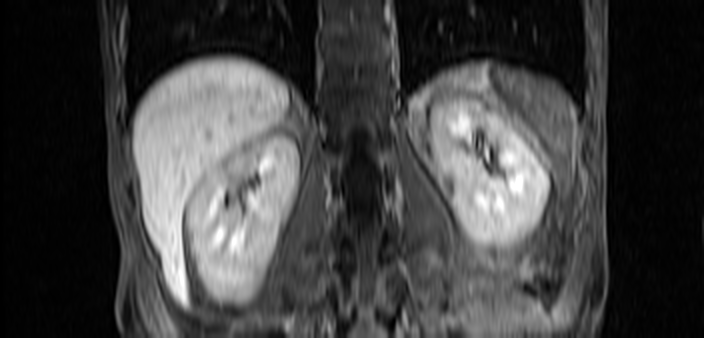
Gadoxetic acid (Gd-EOB-DTPA) enhanced liver MRI, hepatobiliary phase, coronal reformatted image.
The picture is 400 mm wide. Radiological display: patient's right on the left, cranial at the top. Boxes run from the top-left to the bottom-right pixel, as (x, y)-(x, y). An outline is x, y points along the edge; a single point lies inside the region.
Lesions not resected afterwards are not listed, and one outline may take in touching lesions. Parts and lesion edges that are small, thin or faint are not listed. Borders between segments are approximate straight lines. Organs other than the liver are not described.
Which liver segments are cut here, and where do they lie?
Segment VI lies at (170, 163). Segment VII: (220, 92).
No resected lesion lies on this slice.